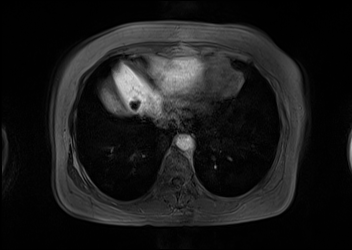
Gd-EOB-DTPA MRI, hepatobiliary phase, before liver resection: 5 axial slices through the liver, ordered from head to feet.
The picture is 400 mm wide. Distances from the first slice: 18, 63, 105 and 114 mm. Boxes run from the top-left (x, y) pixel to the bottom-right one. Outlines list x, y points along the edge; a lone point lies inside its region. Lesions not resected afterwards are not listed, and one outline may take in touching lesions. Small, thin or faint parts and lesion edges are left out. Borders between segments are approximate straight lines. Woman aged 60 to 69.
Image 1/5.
Cuts segments II, IV and VIII.
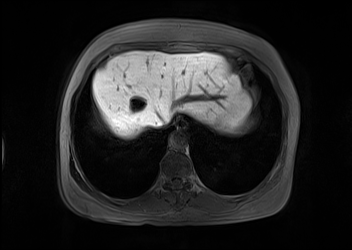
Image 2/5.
Cuts segments II, IV, VII and VIII.
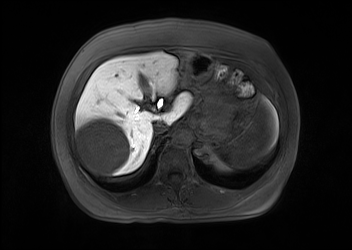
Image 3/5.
Cuts segments I, III, IV, V and VI. Hepatic lesion at (75, 117) to (129, 175), located in segment VI, longest diameter 69 mm here, darker than the surrounding parenchyma.
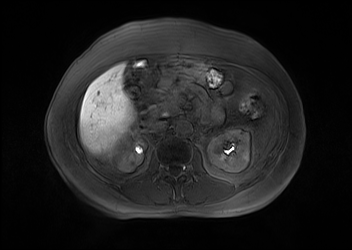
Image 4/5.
Cuts segments V and VI.
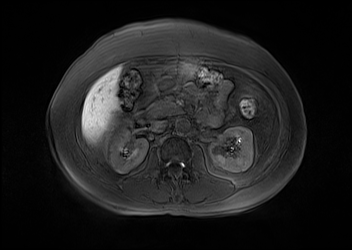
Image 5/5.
Cuts the liver.
Impression: hepatic lesion in segment VI with extension into segment VII, up to 69 mm across; later resected. Histology of the resected specimen: hepatocellular carcinoma. Non-tumoral liver on pathology: fibrosis or cirrhosis.